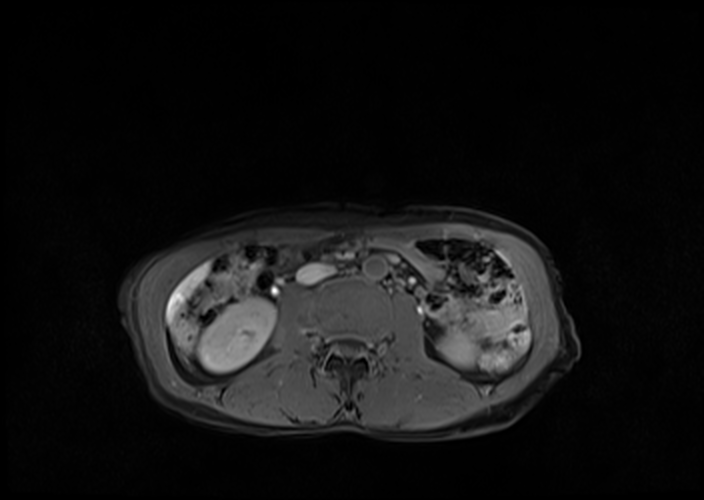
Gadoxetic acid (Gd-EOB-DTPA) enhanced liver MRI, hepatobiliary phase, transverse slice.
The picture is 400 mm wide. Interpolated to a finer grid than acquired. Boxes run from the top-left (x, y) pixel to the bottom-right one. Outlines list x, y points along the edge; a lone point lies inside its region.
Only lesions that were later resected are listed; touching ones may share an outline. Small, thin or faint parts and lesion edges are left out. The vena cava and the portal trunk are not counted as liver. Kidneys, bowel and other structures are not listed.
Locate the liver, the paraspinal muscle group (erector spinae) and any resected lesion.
Liver: outline 202,262 211,262 211,269 209,270 207,277 202,279 195,286 193,293 181,304 181,309 175,316 173,323 166,323 166,304 170,299 170,294 176,289 176,286 188,274 191,274. The right paraspinal muscle group (erector spinae) is seen at outline 298,370 305,370 310,380 316,374 323,374 328,380 337,382 337,395 333,400 335,411 327,419 260,421 234,413 222,403 222,394 234,384 250,378 265,378 276,372. The left paraspinal muscle group (erector spinae) occupies outline 388,374 412,382 426,378 453,380 471,388 477,394 477,403 473,409 439,423 366,423 358,411 360,400 356,386 360,380 383,380.